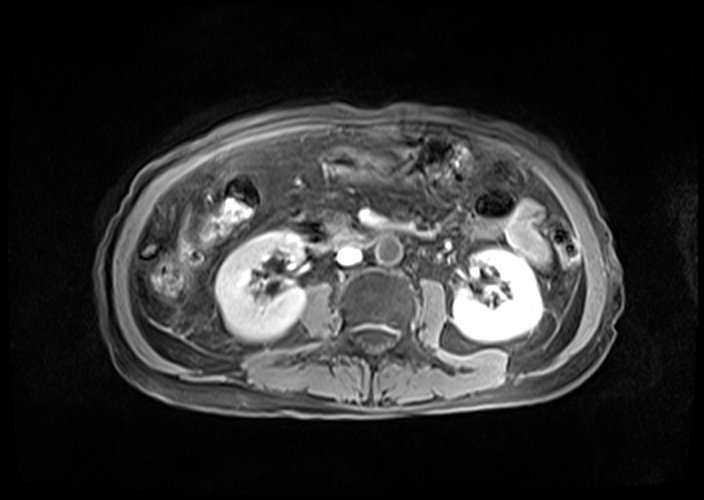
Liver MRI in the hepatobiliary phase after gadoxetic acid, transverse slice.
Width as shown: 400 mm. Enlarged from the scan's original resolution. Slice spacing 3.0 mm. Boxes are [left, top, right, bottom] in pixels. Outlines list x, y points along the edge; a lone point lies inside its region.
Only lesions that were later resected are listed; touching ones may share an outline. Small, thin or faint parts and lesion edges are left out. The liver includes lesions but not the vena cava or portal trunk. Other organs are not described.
The liver is seen at (184, 251). The right paraspinal musculature occupies outline 308,364 327,366 330,370 340,364 357,366 361,370 359,399 336,399 312,393 309,389 270,389 260,387 250,379 258,368. The left paraspinal musculature is seen at outline 392,364 412,370 431,368 452,378 468,374 505,374 507,379 499,387 482,389 459,397 434,395 427,399 400,403 378,391 378,374.